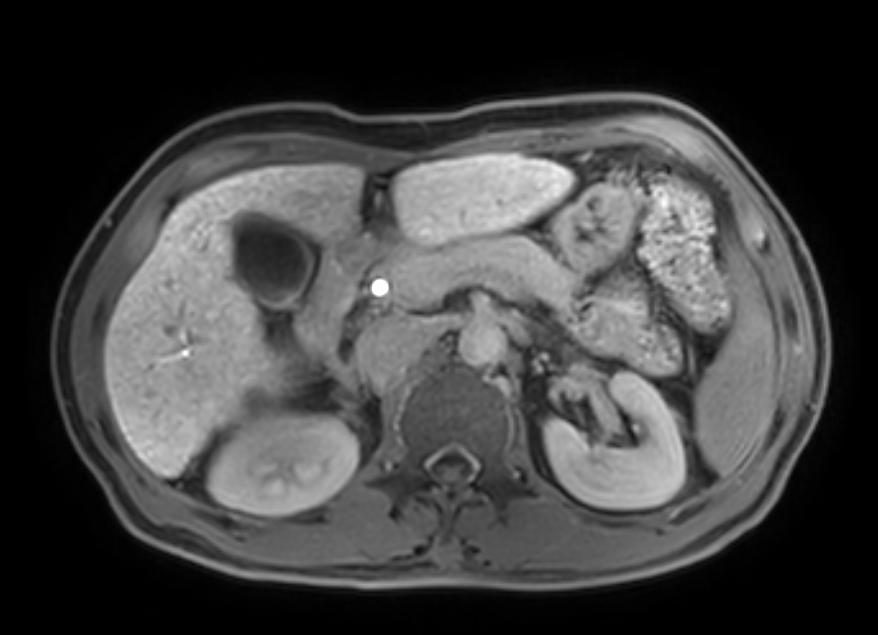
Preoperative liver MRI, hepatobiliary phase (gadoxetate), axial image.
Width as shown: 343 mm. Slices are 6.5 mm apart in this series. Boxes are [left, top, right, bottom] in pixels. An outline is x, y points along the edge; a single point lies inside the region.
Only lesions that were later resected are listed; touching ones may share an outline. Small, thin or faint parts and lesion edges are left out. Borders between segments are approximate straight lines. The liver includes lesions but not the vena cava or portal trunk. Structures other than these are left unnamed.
The liver lies at outline 269,164 349,165 362,170 356,226 344,242 329,245 288,220 256,214 229,224 229,250 261,334 254,337 282,369 284,385 275,395 262,389 249,392 248,414 240,424 217,429 182,476 160,475 135,453 115,420 104,375 110,312 158,240 165,216 180,200 230,175 and outline 465,155 515,155 556,163 567,168 575,181 553,205 510,229 457,234 445,243 418,242 403,227 390,200 391,177 420,163. The spleen is seen at outline 743,276 750,279 754,302 769,322 769,391 750,445 735,466 724,471 708,460 701,445 701,396 736,333. The right back muscle group (paraspinal) is seen at outline 360,485 387,491 394,500 433,505 436,518 429,538 408,554 335,561 300,561 248,550 248,543 276,528 325,520 332,505. The left back muscle group (paraspinal) is seen at outline 518,497 544,498 605,529 653,530 659,541 637,557 595,564 506,566 484,561 478,543 458,533 456,519 468,508 483,507 504,523 506,507.